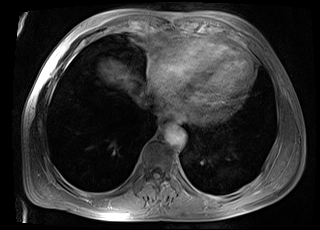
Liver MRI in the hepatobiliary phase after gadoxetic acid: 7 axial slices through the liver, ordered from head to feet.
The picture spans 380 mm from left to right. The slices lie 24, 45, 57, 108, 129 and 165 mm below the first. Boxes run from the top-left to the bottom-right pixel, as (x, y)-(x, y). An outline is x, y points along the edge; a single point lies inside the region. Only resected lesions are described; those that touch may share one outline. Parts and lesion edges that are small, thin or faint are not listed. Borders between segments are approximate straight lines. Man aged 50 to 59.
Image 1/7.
Seen here: segment VIII.
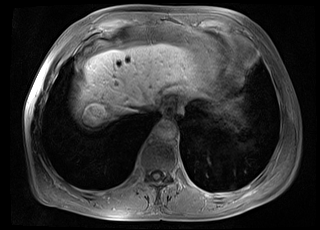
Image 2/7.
Seen here: segments II, IV, VII and VIII. Focal liver lesion at (81, 101)-(111, 128), located in segment VII, measuring 40 mm on this slice.
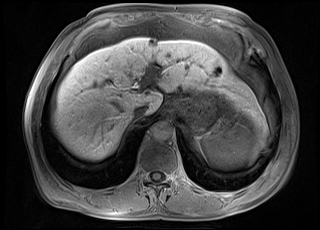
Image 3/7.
Seen here: segments I, III, IV, VII and VIII.
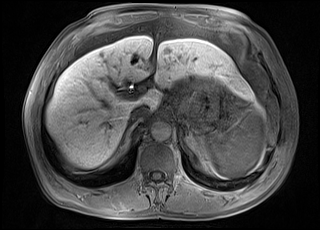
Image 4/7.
Seen here: segments I, III, IV, VII and VIII.
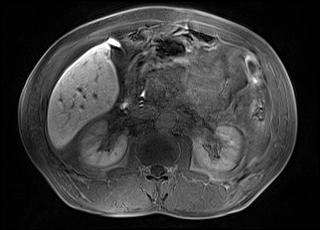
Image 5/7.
Seen here: segments V and VI.
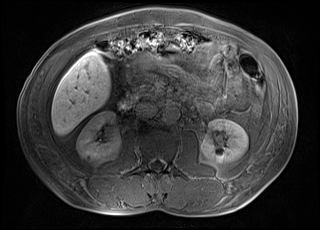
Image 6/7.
Seen here: segments V and VI.
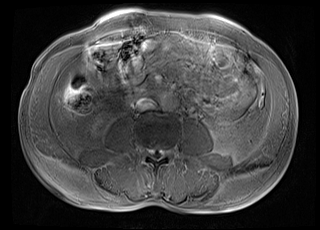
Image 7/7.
Seen here: the liver.
Summary: focal liver lesion in segment VII, up to 40 mm across; later resected. Pathology after resection: hepatocellular carcinoma. Pathology of the surrounding liver: hepatitis.